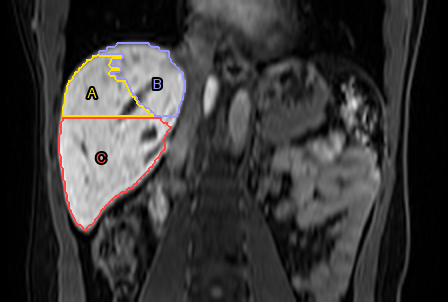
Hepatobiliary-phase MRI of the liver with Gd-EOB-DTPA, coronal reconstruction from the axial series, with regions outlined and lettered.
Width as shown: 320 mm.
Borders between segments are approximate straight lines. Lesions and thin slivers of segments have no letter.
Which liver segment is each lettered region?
A: segment VII
B: segment VIII
C: segment VI